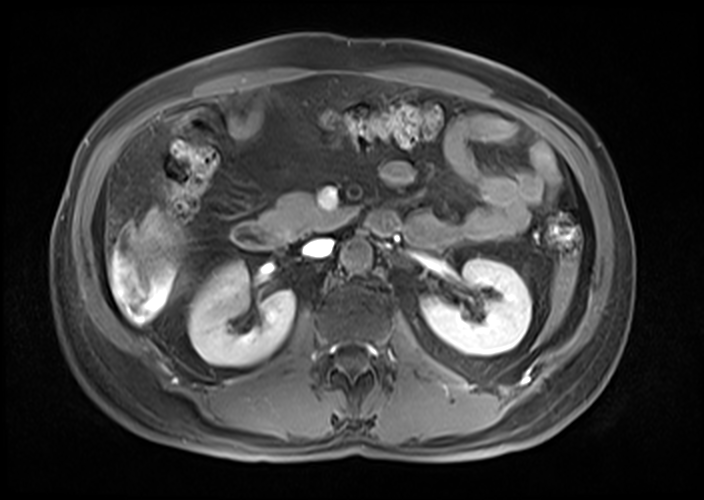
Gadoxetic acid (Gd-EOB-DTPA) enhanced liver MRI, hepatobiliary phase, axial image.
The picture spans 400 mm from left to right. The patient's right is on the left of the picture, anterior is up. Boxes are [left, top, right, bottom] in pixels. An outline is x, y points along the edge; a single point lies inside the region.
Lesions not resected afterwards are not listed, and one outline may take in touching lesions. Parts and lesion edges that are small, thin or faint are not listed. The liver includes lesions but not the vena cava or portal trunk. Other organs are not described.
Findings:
- Liver: outline 156,206 171,210 177,227 183,232 183,253 179,254 173,287 167,290 169,299 167,295 163,298 153,321 138,325 122,311 112,289 114,242 124,220 133,220 135,224
- Spleen: outline 566,262 575,262 577,269 575,270 573,285 565,300 565,311 553,331 541,343 538,343 538,338 546,327 546,322 554,309 554,298 552,297 554,276 558,275 560,266 563,266
- Right back muscle group (paraspinal): outline 288,382 303,384 318,400 341,388 347,409 339,419 335,415 329,418 325,433 311,437 276,437 241,425 226,425 210,409 212,398
- Left back muscle group (paraspinal): outline 376,386 381,388 382,396 393,394 399,386 439,392 452,398 491,398 493,417 483,427 465,435 384,441 370,435 376,420 373,417 362,419 362,398 367,398
- Liver lesion: outline 156,206 183,232 183,253 179,254 173,287 167,290 169,299 167,295 163,298 153,321 138,325 122,311 112,289 114,242 124,220 133,220 133,225 141,228; 68 mm across on this slice